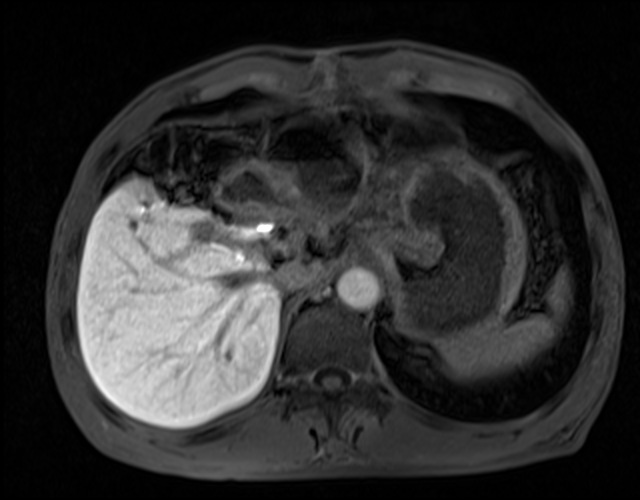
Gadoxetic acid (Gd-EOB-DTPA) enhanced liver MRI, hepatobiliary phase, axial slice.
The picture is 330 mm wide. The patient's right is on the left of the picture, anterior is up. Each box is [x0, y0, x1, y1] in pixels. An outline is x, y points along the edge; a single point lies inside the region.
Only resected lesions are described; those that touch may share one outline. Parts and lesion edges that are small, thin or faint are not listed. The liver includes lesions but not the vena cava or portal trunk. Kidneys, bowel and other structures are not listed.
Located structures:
- Liver: outline 134,172 149,176 168,202 217,214 248,248 271,262 267,275 279,294 279,325 273,357 259,391 229,413 191,427 166,427 134,419 102,395 84,367 82,344 76,331 76,288 82,248 102,196
- Spleen: outline 536,316 545,316 559,326 555,337 525,361 481,375 454,373 434,343 441,338 452,344 471,344 and outline 562,268 567,270 567,317 560,321 552,311 552,304 546,299 546,292 552,289